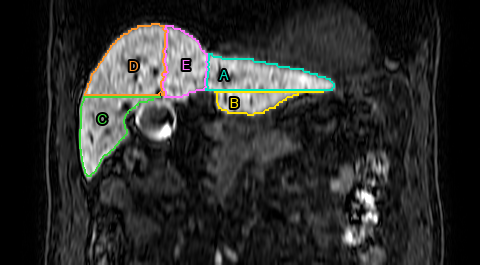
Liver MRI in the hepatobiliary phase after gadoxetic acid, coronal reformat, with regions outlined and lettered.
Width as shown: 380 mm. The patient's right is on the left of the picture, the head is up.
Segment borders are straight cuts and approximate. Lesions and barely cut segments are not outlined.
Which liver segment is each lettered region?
A: Couinaud segment II
B: Couinaud segment III
C: Couinaud segment V
D: Couinaud segment VIII
E: Couinaud segment IV